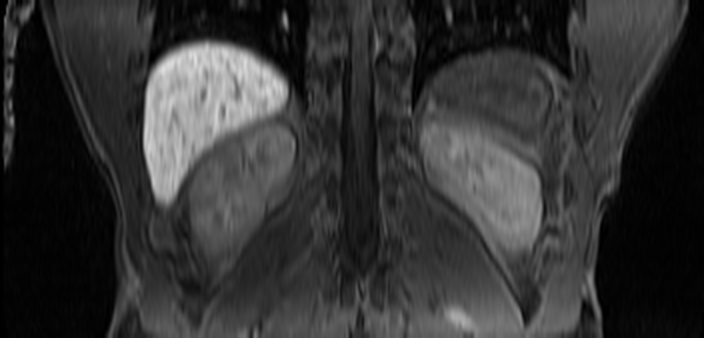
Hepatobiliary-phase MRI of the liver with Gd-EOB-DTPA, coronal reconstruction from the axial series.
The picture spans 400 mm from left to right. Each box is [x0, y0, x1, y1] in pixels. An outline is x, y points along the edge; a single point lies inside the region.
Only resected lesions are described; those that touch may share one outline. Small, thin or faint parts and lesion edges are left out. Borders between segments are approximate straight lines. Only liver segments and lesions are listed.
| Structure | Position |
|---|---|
| segment VI | (169, 155) |
| segment VII | (209, 86) |
No lesion that was later resected is cut by this slice.